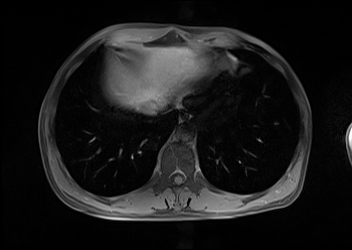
Hepatobiliary-phase MRI of the liver with Gd-EOB-DTPA: 7 axial slices through the liver, ordered from head to feet.
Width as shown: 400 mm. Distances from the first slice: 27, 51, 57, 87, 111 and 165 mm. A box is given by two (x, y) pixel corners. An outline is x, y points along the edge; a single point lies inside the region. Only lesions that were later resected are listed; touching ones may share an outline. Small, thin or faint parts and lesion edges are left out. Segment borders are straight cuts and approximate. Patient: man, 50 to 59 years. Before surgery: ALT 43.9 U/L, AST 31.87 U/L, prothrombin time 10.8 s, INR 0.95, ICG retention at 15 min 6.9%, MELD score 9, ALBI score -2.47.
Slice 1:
Cuts segments II, IV and VIII.
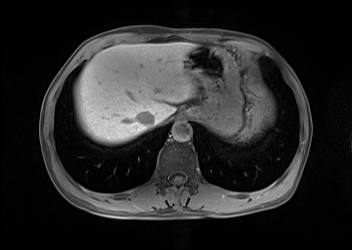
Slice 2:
Cuts segments I, II, IV, VII and VIII.
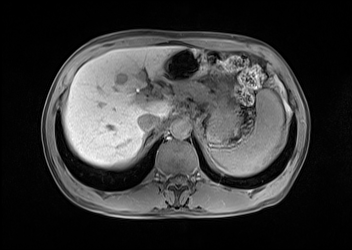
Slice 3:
Cuts segments I, III, IV, VII and VIII. Hepatic lesion at (114, 73)-(128, 85), in segment IV, measuring 18 mm on this slice, darker than the surrounding parenchyma.
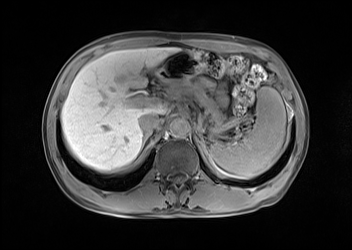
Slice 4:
Cuts segments I, III, IV, VII and VIII. Hepatic lesion at (114, 75)-(125, 83), in segment IV, 14 mm across on this slice, darker than the surrounding parenchyma.
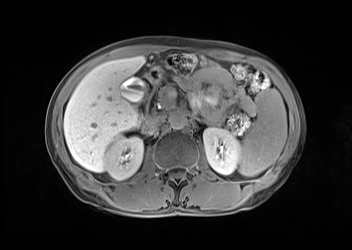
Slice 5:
Cuts segments IV, V and VI.
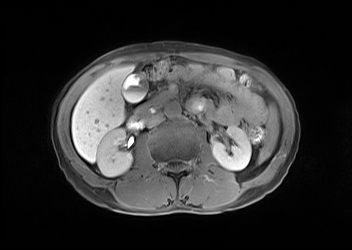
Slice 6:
Cuts segments IV, V and VI.
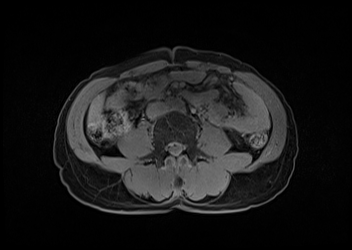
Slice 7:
Cuts the liver.
Impression: hepatic lesion in segment IV, up to 18 mm across; later resected. Histology of the resected specimen: hepatocellular carcinoma.
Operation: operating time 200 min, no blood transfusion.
Outcome: no grade B/C post-hepatectomy liver failure.